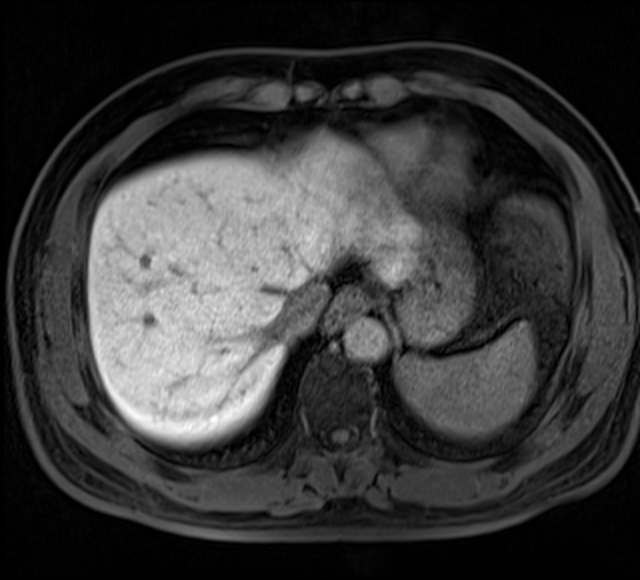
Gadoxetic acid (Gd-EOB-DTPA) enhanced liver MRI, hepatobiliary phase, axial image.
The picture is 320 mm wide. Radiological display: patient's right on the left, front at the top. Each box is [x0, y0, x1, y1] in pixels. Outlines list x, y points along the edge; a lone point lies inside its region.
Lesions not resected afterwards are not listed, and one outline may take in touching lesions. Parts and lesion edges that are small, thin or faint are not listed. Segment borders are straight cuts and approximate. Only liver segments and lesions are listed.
Couinaud segment II: outline 318,134 329,134 363,152 383,178 391,201 417,226 419,239 413,248 413,263 403,277 395,281 384,279 374,258 359,247 342,249 325,267 308,273 284,164 301,154. Couinaud segment IV: outline 214,154 283,164 307,275 299,285 282,291 281,301 116,191 124,182 154,168. Couinaud segment VII lies at outline 264,334 281,348 281,359 261,403 239,423 207,437 172,439 138,427 122,413 104,383 108,378. Couinaud segment VIII: outline 114,190 238,276 277,298 281,309 263,328 265,333 104,379 90,331 88,258 96,214.